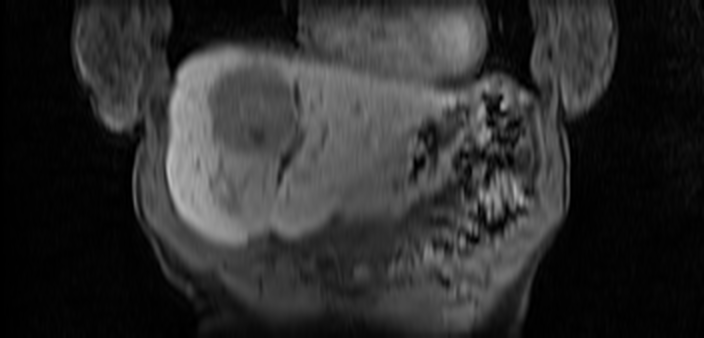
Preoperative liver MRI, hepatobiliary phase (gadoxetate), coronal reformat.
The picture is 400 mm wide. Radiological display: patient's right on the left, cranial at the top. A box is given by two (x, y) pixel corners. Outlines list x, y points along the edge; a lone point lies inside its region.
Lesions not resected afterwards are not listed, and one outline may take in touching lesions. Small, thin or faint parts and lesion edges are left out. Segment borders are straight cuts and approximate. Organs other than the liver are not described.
{"S2": "(355, 99)", "S3": "(332, 160)", "S4": "(240, 108)", "S5": "(188, 177)", "liver lesion": "(208, 63)-(301, 157); lying in S4; 60 mm across on this slice; hypointense to the surrounding liver"}